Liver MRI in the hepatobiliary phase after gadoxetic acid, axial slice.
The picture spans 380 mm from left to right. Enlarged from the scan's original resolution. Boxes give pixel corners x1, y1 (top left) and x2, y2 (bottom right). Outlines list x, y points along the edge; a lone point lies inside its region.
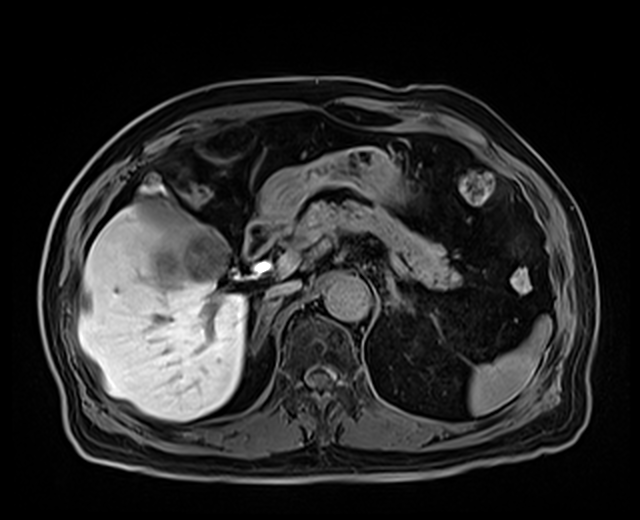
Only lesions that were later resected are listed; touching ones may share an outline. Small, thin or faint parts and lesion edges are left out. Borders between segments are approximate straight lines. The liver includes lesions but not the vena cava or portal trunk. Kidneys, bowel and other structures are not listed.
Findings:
- Liver: x1=78 y1=196 x2=245 y2=421
- Spleen: outline 540,318 549,320 549,339 525,383 497,407 474,415 472,386 476,372 484,366 495,366 506,356 517,354 536,333
- Liver lesion: x1=150 y1=226 x2=233 y2=289; located in segment V; 50 mm across on this slice; hypointense relative to the liver